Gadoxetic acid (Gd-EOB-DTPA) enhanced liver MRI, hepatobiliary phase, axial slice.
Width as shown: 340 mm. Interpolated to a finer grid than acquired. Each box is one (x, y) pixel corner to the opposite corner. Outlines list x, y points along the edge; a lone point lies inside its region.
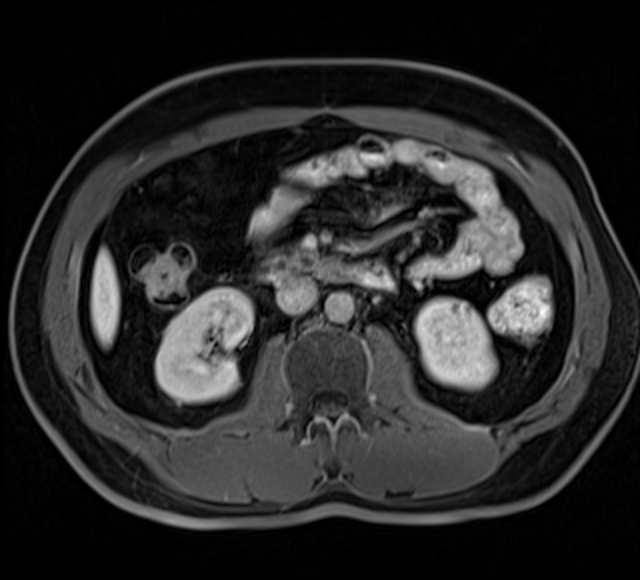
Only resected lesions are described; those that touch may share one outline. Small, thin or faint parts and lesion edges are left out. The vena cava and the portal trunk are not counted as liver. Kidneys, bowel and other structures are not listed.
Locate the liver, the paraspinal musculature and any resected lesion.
The liver is seen at (92, 252) to (117, 341). Right paraspinal musculature: (168, 430) to (325, 501). The left paraspinal musculature lies at (342, 426) to (493, 497).